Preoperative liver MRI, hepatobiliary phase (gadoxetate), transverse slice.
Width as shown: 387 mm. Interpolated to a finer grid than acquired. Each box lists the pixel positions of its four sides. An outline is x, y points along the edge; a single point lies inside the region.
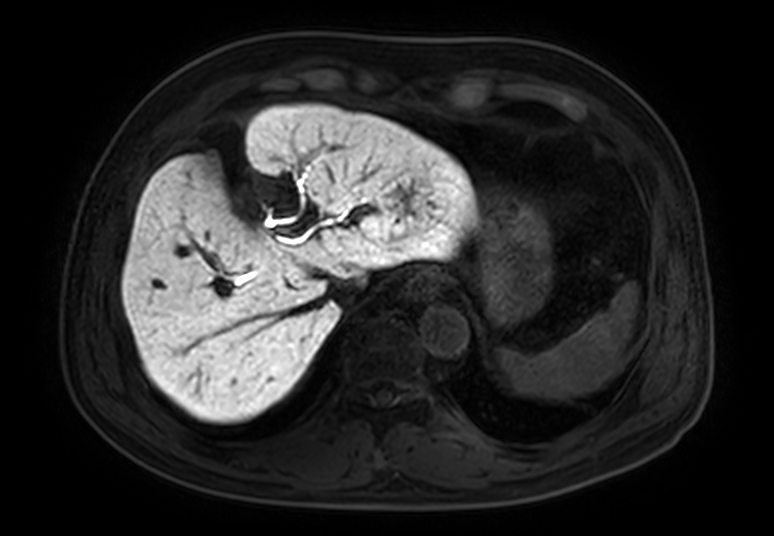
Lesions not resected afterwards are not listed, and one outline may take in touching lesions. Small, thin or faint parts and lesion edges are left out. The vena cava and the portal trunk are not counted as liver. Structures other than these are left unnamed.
The liver occupies left=124, top=110, right=475, bottom=421. The spleen is seen at outline (630, 282) (639, 286) (635, 323) (631, 324) (629, 341) (619, 354) (617, 369) (599, 387) (581, 395) (544, 395) (522, 391) (502, 377) (496, 354) (517, 352) (522, 358) (539, 358) (540, 354) (553, 352) (590, 318) (605, 312). The lesion lies at left=378, top=176, right=447, bottom=243, measuring 40 mm on this slice.